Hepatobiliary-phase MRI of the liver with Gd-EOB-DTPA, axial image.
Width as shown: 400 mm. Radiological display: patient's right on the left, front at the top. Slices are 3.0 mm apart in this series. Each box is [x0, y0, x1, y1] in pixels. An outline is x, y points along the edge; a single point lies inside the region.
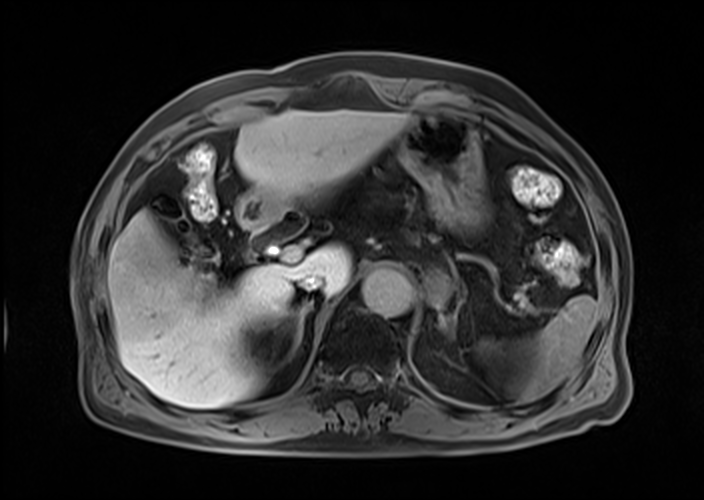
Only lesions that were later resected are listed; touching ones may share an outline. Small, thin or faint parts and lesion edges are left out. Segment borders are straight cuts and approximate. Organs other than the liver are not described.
{"segment I (caudate lobe)": "outline 326,246 343,248 349,254 349,261 351,262 351,271 347,283 335,295 326,293 326,282 319,277 313,275 296,277 294,275 294,268 302,260 305,260 312,252", "segment III (left lateral section, inferior)": "outline 342,108 358,112 407,112 409,119 395,137 351,175 318,187 317,191 279,201 262,197 242,173 236,159 236,138 242,122 257,122 286,110 331,112", "segment V (right anterior section, inferior)": "outline 142,208 159,228 167,251 182,266 195,272 191,282 194,300 209,300 225,294 250,268 266,264 293,270 293,295 285,303 273,307 116,347 108,287 108,252 114,238", "segment VI (right posterior section, inferior)": "outline 280,304 283,307 277,317 262,321 243,334 249,355 261,374 261,389 247,401 225,409 184,409 156,397 122,365 116,351 128,344"}
No resected lesion lies on this slice.